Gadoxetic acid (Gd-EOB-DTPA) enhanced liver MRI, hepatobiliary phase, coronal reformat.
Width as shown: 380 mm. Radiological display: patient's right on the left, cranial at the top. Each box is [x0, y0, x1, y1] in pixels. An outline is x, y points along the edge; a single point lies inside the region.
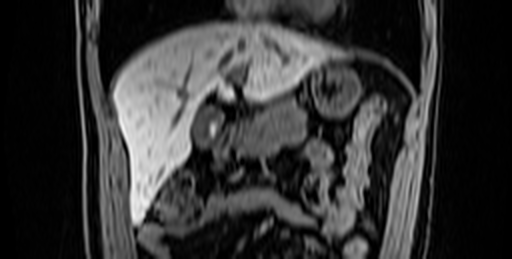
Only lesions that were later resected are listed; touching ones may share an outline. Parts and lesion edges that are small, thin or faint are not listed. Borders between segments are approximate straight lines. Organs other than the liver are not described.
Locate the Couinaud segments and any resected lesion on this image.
S2 lies at outline 247,24 268,24 270,28 298,32 300,36 310,36 312,40 326,40 335,49 341,49 343,55 322,60 306,72 249,72 244,59 244,29. S3 occupies outline 250,73 303,73 303,75 296,84 287,88 284,92 279,92 276,96 269,96 266,100 253,100 244,91 244,86 250,79. S4 lies at outline 221,24 245,25 243,29 245,68 232,68 230,72 225,72 221,78 223,83 233,90 230,100 227,100 220,91 220,69 222,67. S5 lies at outline 115,93 177,93 183,101 188,99 190,93 205,93 189,126 191,144 185,160 157,187 140,222 132,221 130,150 120,128. S8: outline 189,24 219,25 219,88 213,88 210,92 187,92 184,88 178,92 116,92 116,82 130,57 134,57 153,40 161,40 169,32 179,32.
No resected lesion lies on this slice.